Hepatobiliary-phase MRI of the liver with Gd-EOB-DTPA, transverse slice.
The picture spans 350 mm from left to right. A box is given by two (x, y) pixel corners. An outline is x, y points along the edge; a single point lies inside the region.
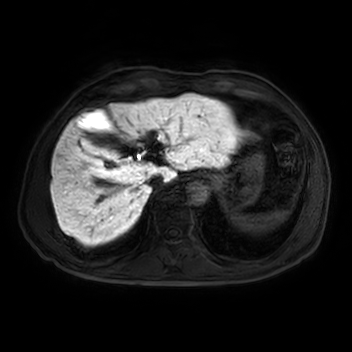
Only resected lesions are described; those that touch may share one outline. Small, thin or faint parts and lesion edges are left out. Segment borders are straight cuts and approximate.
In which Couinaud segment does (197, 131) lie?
S2.
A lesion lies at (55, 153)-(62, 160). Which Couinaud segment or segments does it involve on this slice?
S8.
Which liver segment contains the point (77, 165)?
S8.
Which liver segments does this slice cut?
S1, S2, S4, S7 and S8.
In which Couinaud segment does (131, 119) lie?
S4.